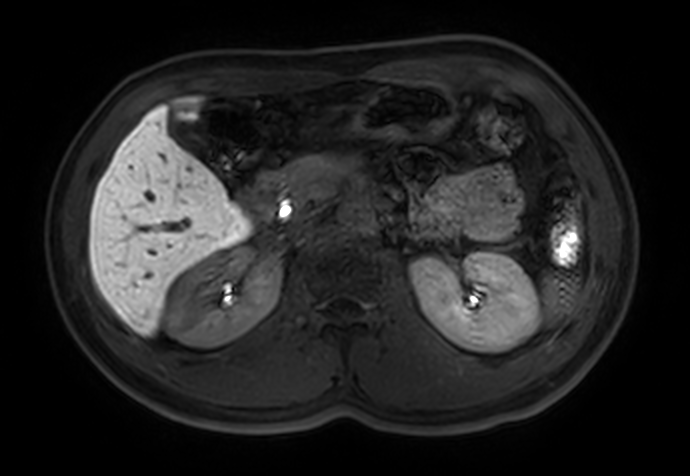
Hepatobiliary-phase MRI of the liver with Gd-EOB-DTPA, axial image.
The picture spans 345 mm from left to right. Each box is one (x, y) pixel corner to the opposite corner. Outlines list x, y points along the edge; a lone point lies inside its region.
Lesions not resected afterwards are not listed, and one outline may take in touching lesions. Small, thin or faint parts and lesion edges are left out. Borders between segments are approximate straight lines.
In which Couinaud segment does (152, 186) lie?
Segment V.
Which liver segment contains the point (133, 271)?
Segment VI.
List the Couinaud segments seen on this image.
Segments V and VI.
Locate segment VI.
Outline 90,234 243,237 182,269 165,290 155,327 149,333 140,333 100,291 90,263.